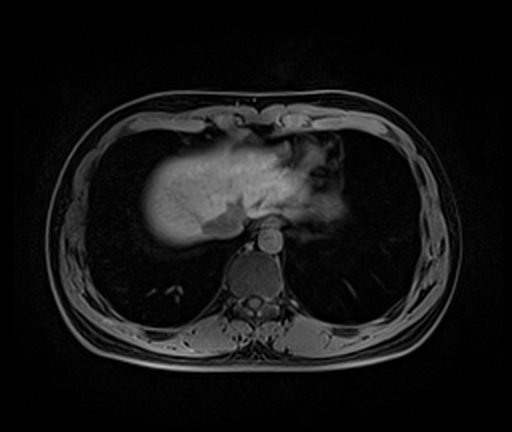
Liver MRI in the hepatobiliary phase after gadoxetic acid, axial image.
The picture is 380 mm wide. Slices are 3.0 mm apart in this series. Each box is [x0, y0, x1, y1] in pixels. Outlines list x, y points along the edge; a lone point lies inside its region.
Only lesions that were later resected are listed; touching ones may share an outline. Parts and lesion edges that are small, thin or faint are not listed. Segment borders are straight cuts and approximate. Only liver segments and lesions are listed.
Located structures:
- Segment II: outline 236,154 271,156 280,170 288,174 297,174 301,178 305,188 303,197 295,203 282,203 273,211 250,215 240,201
- Segment IV: outline 210,152 235,154 239,201 224,203 224,200 216,193 216,190 208,183 208,180 190,159 192,156 209,154
- Segment VII: outline 152,224 158,226 201,226 201,237 191,241 170,241 158,235
- Segment VIII: outline 176,158 189,158 223,203 227,204 217,217 203,225 158,225 150,223 148,219 146,194 152,176 162,164